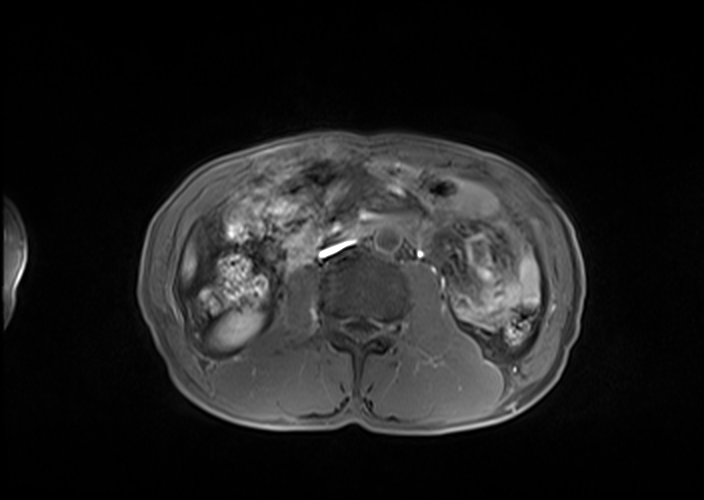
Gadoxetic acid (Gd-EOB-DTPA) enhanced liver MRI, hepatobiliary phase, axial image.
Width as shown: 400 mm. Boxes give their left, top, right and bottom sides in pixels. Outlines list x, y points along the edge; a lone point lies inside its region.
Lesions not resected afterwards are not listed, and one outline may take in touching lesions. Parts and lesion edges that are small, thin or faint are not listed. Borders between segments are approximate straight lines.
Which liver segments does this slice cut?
Couinaud segment VI.